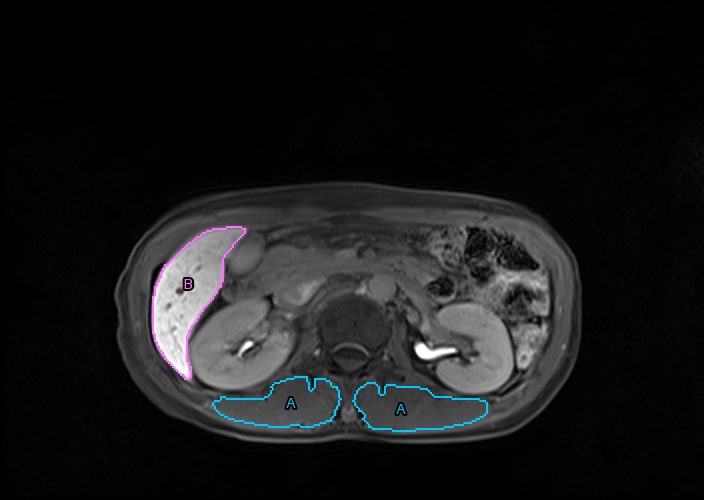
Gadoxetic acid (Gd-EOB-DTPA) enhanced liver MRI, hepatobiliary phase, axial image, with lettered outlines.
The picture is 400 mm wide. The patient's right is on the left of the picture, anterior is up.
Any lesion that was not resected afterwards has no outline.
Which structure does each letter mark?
A: paraspinal muscle group (erector spinae)
B: liver